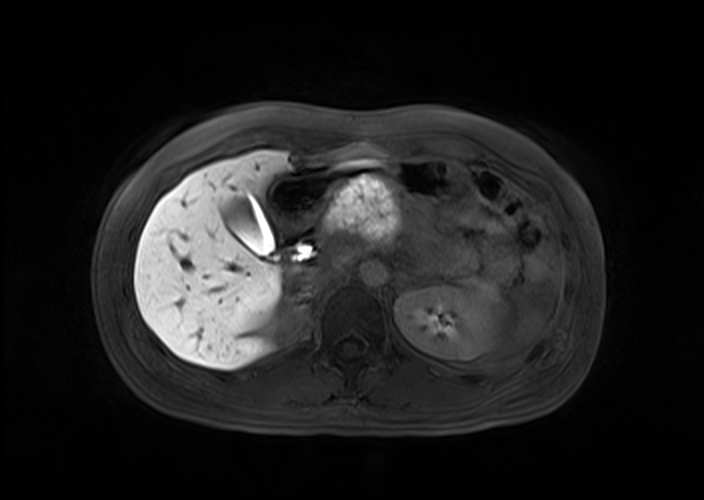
Gd-EOB-DTPA MRI, hepatobiliary phase, before liver resection, transverse slice.
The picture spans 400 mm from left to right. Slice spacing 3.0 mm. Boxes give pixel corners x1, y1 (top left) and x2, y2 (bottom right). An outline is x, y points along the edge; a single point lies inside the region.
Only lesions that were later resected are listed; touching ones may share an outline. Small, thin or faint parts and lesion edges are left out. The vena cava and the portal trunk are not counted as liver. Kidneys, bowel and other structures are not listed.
{"liver": "outline 258,150 285,150 291,169 278,171 259,191 226,191 217,200 217,209 221,223 244,248 266,264 277,264 281,270 281,297 265,330 271,340 271,351 239,369 210,369 178,357 140,315 134,291 138,240 158,200 190,172 and outline 360,174 381,178 403,212 401,229 389,241 370,243 357,233 343,229 328,231 322,225 334,192 and outline 354,158 381,158 381,165 376,165 375,167 354,167 353,169 334,169 334,162 353,160", "spleen": "outline 538,296 551,296 553,298 553,303 547,310 543,325 539,326 535,337 526,341 519,349 510,349 508,340 516,331 516,318 520,317 522,302 524,300 535,300", "right paraspinal muscle group": "(294, 383)", "left paraspinal muscle group": "(404, 385)", "lesion": "outline 360,174 371,174 387,184 399,214 395,231 383,239 370,239 343,229 328,231 324,227 324,214 330,211 334,192; measuring 44 mm on this slice"}